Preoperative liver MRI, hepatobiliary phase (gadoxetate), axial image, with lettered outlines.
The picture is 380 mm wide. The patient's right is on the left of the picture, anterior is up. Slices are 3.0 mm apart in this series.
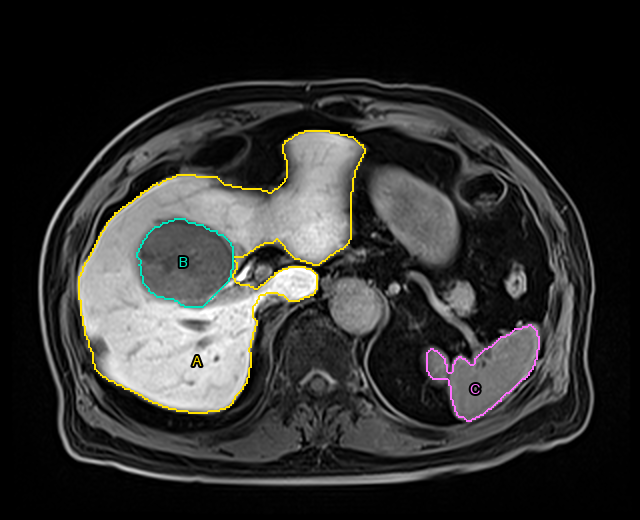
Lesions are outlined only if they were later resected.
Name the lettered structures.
A: liver
B: hepatic lesion (later resected)
C: spleen